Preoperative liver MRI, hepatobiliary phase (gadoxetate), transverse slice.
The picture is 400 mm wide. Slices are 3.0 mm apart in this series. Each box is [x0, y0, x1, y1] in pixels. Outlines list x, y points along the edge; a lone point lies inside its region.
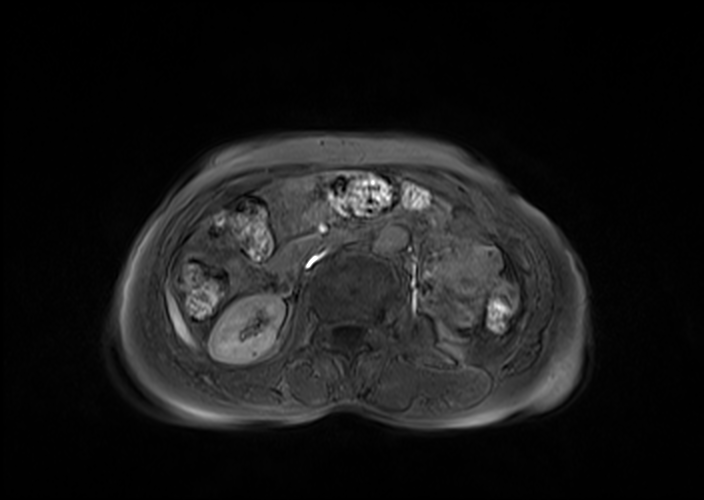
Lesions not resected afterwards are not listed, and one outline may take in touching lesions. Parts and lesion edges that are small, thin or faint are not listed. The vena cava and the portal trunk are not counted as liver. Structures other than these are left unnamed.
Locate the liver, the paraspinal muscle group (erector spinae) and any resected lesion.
The liver is seen at outline 170,296 171,296 171,299 175,302 175,305 177,306 177,309 181,312 181,319 185,322 185,325 187,326 187,331 191,334 191,339 189,341 186,341 176,331 176,328 174,327 174,318 170,315 170,306 168,305 168,298. The right paraspinal muscle group (erector spinae) lies at (263, 387). Left paraspinal muscle group (erector spinae): (389, 381).
No resected lesion lies on this slice.